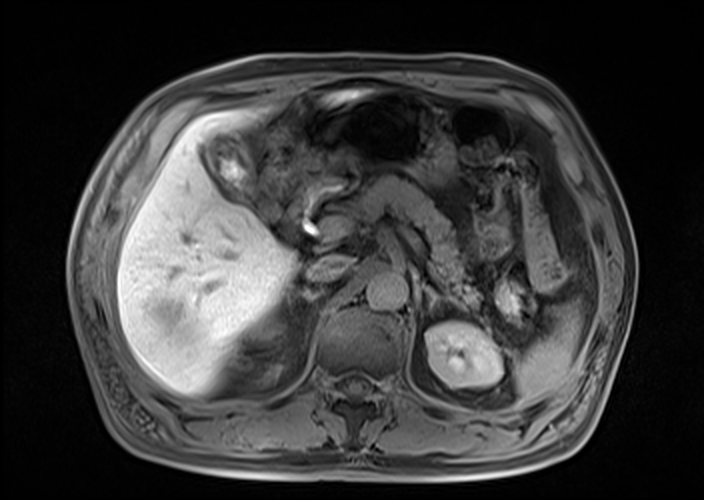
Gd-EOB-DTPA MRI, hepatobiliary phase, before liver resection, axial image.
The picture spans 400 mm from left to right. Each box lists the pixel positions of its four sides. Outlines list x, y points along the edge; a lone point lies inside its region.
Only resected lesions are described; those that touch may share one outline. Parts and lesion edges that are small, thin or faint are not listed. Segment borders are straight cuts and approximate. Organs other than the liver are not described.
Segment 4 occupies outline (220, 112) (249, 112) (251, 115) (243, 123) (232, 125) (227, 129) (208, 131) (202, 125) (200, 118) (210, 114) (219, 114). Segment 5 lies at outline (196, 120) (209, 132) (197, 142) (197, 157) (213, 187) (230, 204) (251, 212) (271, 237) (291, 254) (293, 261) (285, 281) (118, 281) (128, 232) (152, 191) (170, 150). Segment 6 lies at outline (118, 282) (285, 283) (275, 303) (238, 331) (227, 344) (219, 379) (199, 395) (180, 397) (164, 391) (136, 361) (120, 321). Hepatic lesion: left=144, top=296, right=187, bottom=333, located in segment 6, longest diameter 26 mm here, hypointense to the surrounding liver.